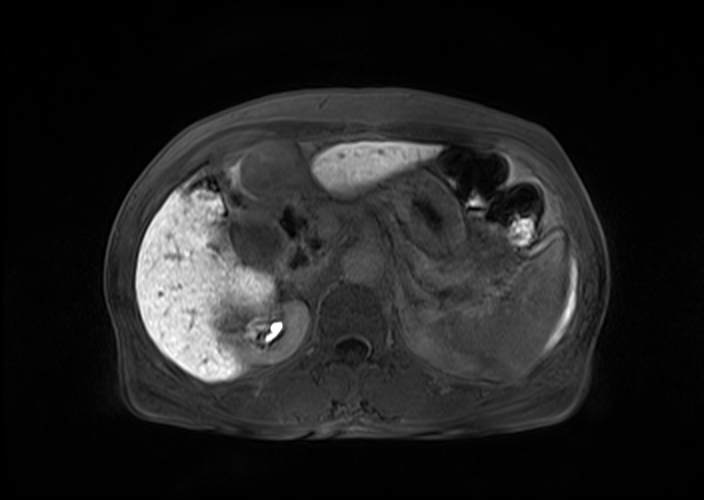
Hepatobiliary-phase MRI of the liver with Gd-EOB-DTPA, transverse slice.
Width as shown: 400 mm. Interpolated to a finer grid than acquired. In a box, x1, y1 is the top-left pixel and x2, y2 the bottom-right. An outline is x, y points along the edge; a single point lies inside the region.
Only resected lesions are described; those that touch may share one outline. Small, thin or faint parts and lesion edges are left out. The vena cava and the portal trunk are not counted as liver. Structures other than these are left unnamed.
Liver: outline 174,192 207,226 211,234 209,245 216,254 231,256 238,266 265,276 271,284 269,295 261,303 230,305 215,322 219,343 229,350 237,364 237,371 225,379 202,379 176,363 152,339 140,313 136,295 138,254 148,226 and point (266, 172) and outline 356,142 413,142 441,146 441,149 431,157 418,159 361,185 345,189 324,185 314,171 314,158 338,144 and outline 572,262 573,267 575,268 575,299 573,300 571,319 569,320 563,335 559,338 559,341 551,349 546,349 544,351 546,342 556,331 556,328 564,315 564,310 566,309 566,302 568,301 568,294 570,293 570,286 572,285 572,278 570,277. The spleen is seen at outline 550,248 561,250 561,309 557,310 555,329 529,359 511,365 492,365 481,357 460,353 438,339 436,326 448,314 466,318 505,316 522,297 524,286 538,271 542,256. The right paraspinal muscle group (erector spinae) is seen at (305, 398). The left paraspinal muscle group (erector spinae) lies at (406, 395). The liver lesion occupies outline 274,140 283,140 293,148 297,156 297,185 283,199 273,203 252,203 236,191 230,179 230,168 244,148 256,142, 40 mm across on this slice.